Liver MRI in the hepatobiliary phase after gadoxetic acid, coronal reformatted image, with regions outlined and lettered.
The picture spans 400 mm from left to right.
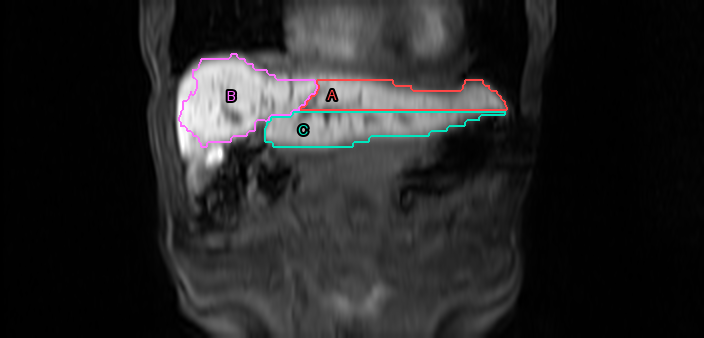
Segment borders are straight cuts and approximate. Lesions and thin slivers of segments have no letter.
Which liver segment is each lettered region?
A: segment II
B: segment IV
C: segment III